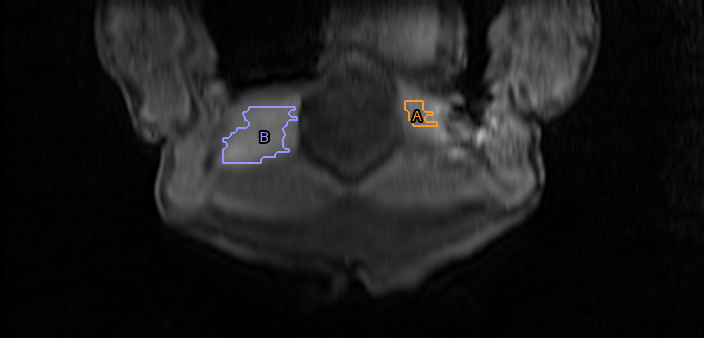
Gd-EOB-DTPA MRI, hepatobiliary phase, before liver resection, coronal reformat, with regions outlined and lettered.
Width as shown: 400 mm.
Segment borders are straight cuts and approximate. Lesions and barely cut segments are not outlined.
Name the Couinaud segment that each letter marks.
A: Couinaud segment II
B: Couinaud segment IV